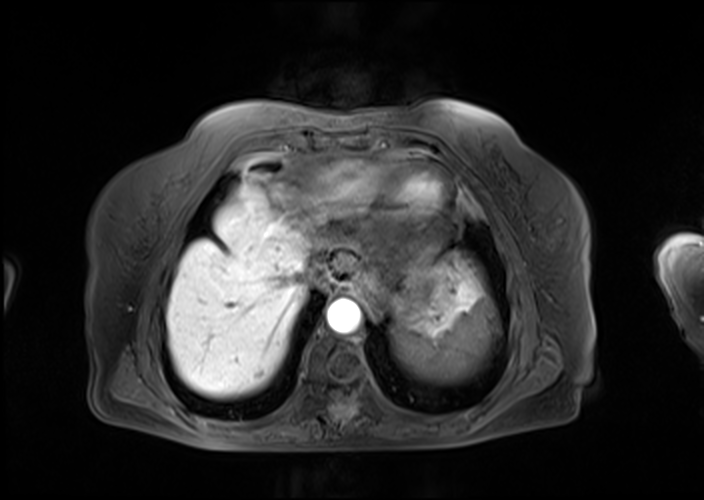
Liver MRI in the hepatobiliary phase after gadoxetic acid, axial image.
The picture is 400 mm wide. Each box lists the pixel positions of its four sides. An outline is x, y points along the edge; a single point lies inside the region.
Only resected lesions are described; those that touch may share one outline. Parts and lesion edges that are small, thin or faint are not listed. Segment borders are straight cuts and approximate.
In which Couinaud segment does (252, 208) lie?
Segment IV (left medial section).
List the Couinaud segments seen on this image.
Segments IV, VII and VIII.
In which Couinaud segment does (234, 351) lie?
Segment VII (right posterior section, superior).
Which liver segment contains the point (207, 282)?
Segment VIII (right anterior section, superior).